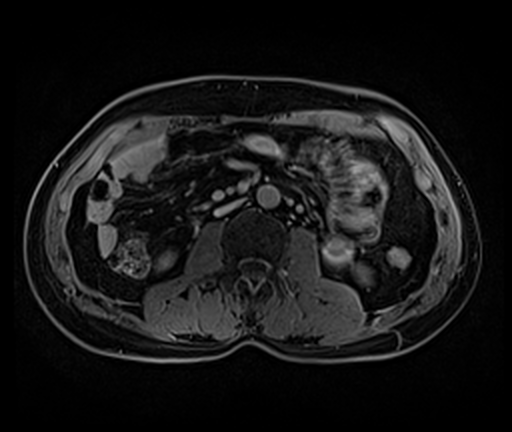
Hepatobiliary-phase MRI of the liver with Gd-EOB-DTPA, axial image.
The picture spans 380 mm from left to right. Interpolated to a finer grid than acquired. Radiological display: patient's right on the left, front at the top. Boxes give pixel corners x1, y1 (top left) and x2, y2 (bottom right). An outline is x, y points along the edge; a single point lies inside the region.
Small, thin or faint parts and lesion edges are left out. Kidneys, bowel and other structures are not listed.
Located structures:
- Right paraspinal muscle group (erector spinae): outline 192,288 195,288 200,296 217,292 220,296 227,294 241,302 241,313 237,318 239,323 235,326 233,335 218,339 203,331 154,331 146,321 148,306 162,300 187,300
- Left paraspinal muscle group (erector spinae): outline 270,298 315,300 322,306 361,316 361,327 351,337 329,341 321,337 298,337 293,333 285,337 270,337 266,335 264,326 258,319 260,304